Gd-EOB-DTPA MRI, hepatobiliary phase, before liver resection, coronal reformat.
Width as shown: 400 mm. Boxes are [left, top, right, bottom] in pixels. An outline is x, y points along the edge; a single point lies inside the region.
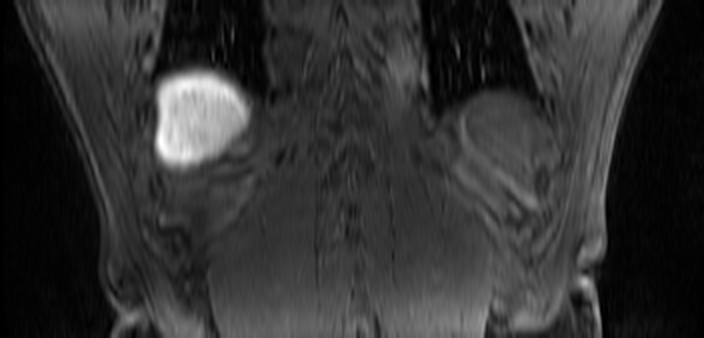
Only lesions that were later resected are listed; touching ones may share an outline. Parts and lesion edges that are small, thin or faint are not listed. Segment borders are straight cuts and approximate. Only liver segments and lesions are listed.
{"Couinaud segment VI": "outline 160,121 244,121 245,125 230,142 216,152 209,152 207,157 197,157 194,163 167,163 158,151 156,141", "Couinaud segment VII": "outline 181,74 214,74 225,85 231,85 247,120 160,120 162,85 169,79 178,79"}
No lesion that was later resected is cut by this slice.